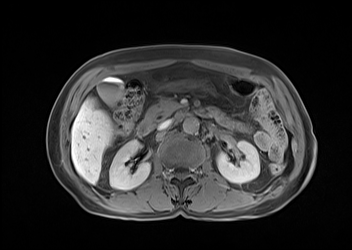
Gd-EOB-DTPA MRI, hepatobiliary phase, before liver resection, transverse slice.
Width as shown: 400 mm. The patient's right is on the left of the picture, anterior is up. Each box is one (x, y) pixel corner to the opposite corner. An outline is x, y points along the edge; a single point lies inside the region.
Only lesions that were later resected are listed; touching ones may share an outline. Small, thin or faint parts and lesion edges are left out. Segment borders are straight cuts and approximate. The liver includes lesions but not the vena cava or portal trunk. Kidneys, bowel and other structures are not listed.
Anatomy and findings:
- Liver: (72, 100) to (111, 183)
- Right paraspinal muscle group: (111, 180) to (177, 211)
- Left paraspinal muscle group: (185, 178) to (250, 211)
No lesion that was later resected is cut by this slice.